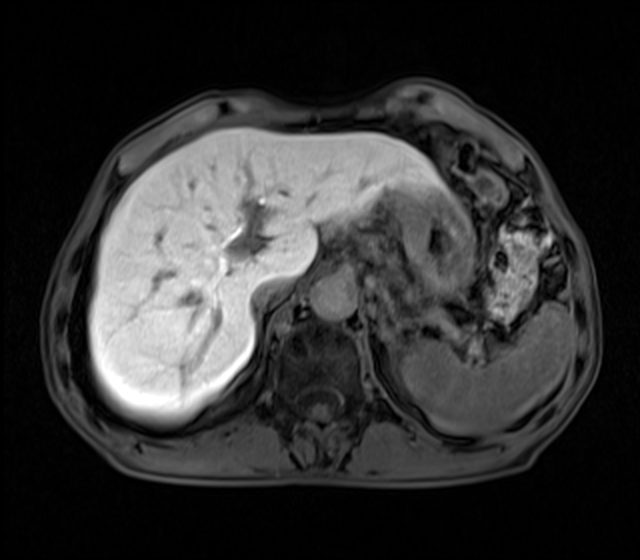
Gadoxetic acid (Gd-EOB-DTPA) enhanced liver MRI, hepatobiliary phase, axial slice.
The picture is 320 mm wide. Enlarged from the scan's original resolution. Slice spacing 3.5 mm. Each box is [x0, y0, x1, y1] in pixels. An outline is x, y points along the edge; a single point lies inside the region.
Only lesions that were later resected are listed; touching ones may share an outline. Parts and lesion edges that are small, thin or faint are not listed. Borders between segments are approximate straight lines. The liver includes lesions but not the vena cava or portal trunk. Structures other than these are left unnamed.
The liver occupies outline 232,128 282,134 389,134 419,148 445,187 434,189 425,199 403,189 384,189 367,209 312,225 317,249 305,271 289,279 264,281 251,292 253,345 247,359 191,411 175,419 150,419 118,403 94,367 90,314 102,230 118,198 150,166 206,134. The spleen is seen at outline 548,304 557,306 569,322 569,347 551,387 533,401 483,429 446,423 418,401 404,364 418,353 420,344 447,350 462,370 487,370 516,351 520,336.
This slice passes through no resected lesion.